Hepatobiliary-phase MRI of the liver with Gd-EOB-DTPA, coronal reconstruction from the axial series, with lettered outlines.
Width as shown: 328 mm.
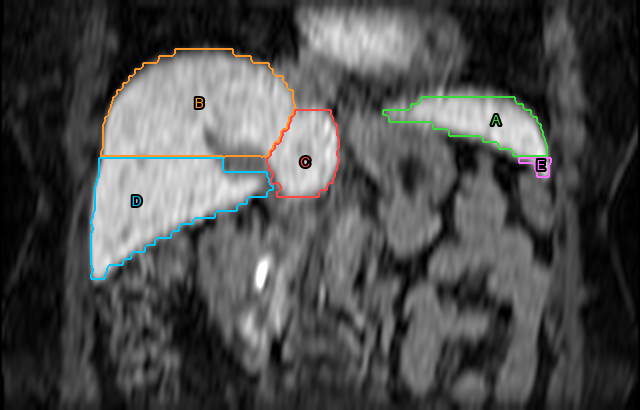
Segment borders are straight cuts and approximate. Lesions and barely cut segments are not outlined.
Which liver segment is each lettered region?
A: segment II
B: segment VIII
C: segment I
D: segment V
E: segment III